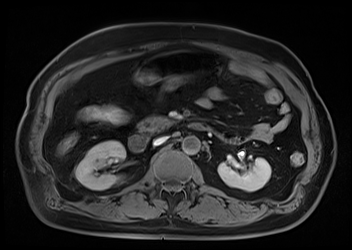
Liver MRI in the hepatobiliary phase after gadoxetic acid, axial slice.
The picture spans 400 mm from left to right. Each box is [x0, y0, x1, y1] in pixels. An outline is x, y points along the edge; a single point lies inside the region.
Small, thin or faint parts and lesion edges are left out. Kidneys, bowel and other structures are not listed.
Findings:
- Right paraspinal musculature: [88, 194, 167, 220]
- Left paraspinal musculature: [176, 197, 260, 224]